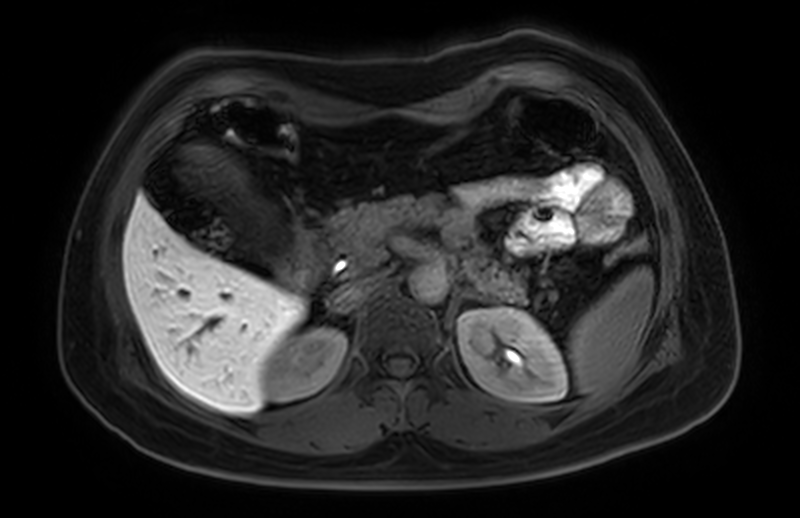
Gd-EOB-DTPA MRI, hepatobiliary phase, before liver resection, transverse slice.
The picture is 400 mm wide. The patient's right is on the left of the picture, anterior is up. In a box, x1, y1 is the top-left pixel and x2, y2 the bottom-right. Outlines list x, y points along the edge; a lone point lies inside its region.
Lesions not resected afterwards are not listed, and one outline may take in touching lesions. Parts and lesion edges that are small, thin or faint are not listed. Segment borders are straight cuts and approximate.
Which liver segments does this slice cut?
Segments V and VI.
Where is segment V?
Outline 140,194 188,246 289,297 130,299 124,281 122,248 128,220.
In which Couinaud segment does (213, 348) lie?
Segment VI.
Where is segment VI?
Outline 168,298 293,298 299,304 297,321 281,334 261,364 261,405 257,409 218,409 178,387 162,371 144,339 130,300.